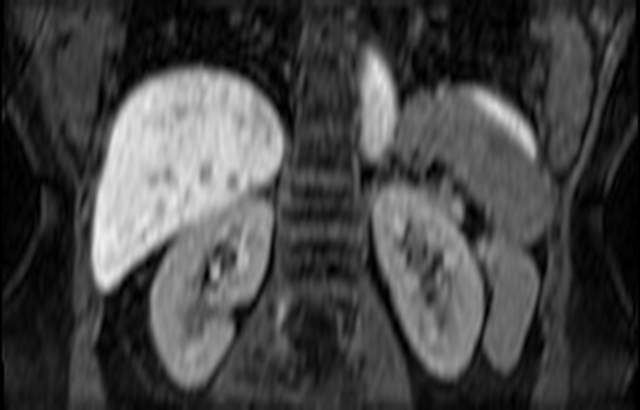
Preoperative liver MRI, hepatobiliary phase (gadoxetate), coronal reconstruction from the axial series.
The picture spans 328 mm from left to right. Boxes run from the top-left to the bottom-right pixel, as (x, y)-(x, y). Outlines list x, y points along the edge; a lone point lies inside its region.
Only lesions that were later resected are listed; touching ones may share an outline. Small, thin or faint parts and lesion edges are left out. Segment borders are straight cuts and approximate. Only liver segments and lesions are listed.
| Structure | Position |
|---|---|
| segment 2 | outline (465, 89) (492, 89) (499, 103) (510, 103) (521, 116) (526, 116) (535, 145) (534, 157) (508, 135) (502, 122) (493, 122) (484, 108) (477, 108) (474, 97) (464, 94) |
| segment 6 | outline (107, 157) (282, 157) (283, 162) (275, 172) (274, 183) (257, 183) (254, 190) (233, 190) (232, 204) (209, 204) (198, 218) (179, 224) (144, 259) (137, 259) (110, 293) (99, 293) (94, 285) (90, 240) (94, 192) |
| segment 7 | outline (163, 68) (228, 68) (231, 75) (246, 75) (249, 82) (254, 82) (269, 97) (279, 117) (285, 131) (281, 156) (108, 156) (114, 117) (132, 83) (146, 82) (149, 75) (160, 75) |
No lesion that was later resected is cut by this slice.